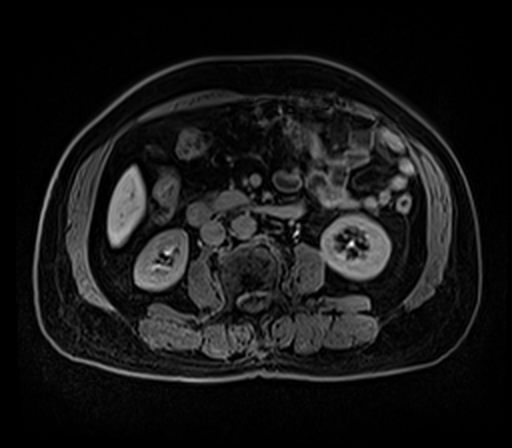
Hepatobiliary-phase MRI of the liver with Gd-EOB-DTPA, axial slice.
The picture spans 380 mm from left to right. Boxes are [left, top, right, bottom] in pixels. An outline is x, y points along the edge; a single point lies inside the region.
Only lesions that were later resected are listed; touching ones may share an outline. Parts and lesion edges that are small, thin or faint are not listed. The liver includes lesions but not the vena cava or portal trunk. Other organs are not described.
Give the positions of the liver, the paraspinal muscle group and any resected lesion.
The liver lies at outline 130,168 137,170 143,186 143,207 141,215 129,233 119,243 112,243 108,235 110,200 120,178. The right paraspinal muscle group lies at outline 144,318 163,318 178,324 189,324 194,328 203,328 212,322 228,326 245,326 251,337 241,349 234,351 227,359 202,355 197,347 191,351 158,349 138,329 140,320. The left paraspinal muscle group is seen at outline 296,314 373,316 377,322 377,333 363,345 322,345 309,351 294,351 293,345 286,347 276,341 272,326 280,316 293,318.